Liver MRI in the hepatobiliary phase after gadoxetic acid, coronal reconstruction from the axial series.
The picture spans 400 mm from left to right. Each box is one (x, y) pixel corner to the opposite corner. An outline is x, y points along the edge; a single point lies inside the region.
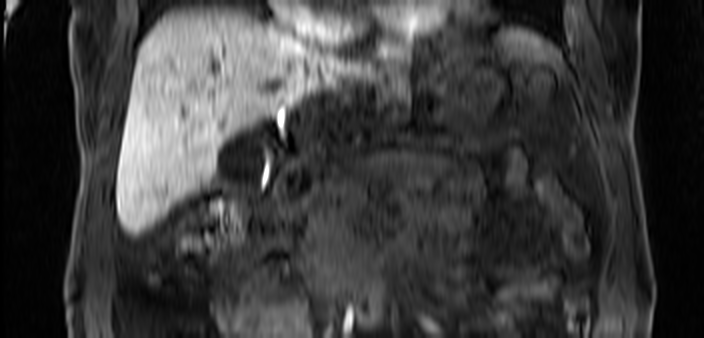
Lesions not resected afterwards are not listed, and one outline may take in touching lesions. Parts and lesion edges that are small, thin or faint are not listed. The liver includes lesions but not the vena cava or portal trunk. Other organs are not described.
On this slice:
- Liver: outline 179,5 236,5 260,26 284,32 309,53 344,58 347,63 368,63 371,72 368,78 345,78 334,89 317,89 294,105 249,120 221,143 206,184 183,194 148,226 131,231 118,209 116,180 134,70 152,27
No resected lesion lies on this slice.